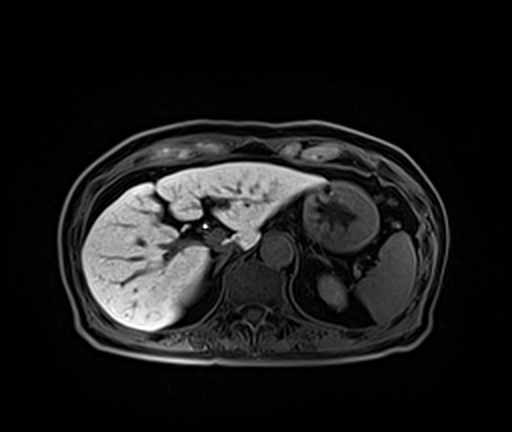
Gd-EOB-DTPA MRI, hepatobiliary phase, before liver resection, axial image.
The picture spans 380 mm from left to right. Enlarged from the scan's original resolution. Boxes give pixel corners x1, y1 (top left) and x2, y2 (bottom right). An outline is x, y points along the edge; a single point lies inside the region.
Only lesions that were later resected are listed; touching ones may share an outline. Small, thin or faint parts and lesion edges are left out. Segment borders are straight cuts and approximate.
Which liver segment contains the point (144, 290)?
S6.
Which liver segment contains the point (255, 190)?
S3.
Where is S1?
Outline 244,226 253,226 259,230 259,239 249,249 244,249 235,239 232,239 234,232.
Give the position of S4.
Outline 190,168 203,168 209,193 199,198 199,207 201,208 199,217 182,219 172,211 170,202 165,197 162,197 155,189 151,191 144,189 142,184 155,186 158,180.
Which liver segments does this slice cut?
S1, S3, S4, S5 and S6.